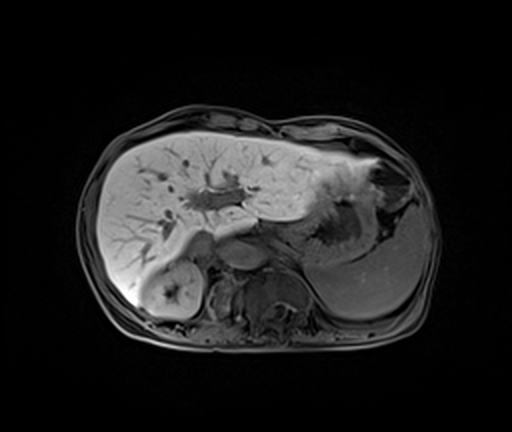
Gd-EOB-DTPA MRI, hepatobiliary phase, before liver resection, axial image.
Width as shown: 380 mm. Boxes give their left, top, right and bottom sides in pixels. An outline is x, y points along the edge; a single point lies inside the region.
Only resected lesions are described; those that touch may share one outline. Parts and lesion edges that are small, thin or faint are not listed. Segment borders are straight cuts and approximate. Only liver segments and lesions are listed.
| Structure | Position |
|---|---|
| S1 | outline (226, 206) (243, 206) (255, 216) (255, 223) (245, 229) (238, 229) (221, 237) (216, 237) (213, 233) (202, 229) (202, 214) (204, 212) (219, 210) |
| S2 | outline (230, 136) (279, 140) (315, 148) (320, 152) (337, 152) (356, 160) (369, 160) (371, 163) (355, 181) (338, 179) (335, 183) (326, 183) (301, 217) (266, 219) (256, 217) (242, 205) (246, 199) (246, 190) (238, 185) |
| S4 | outline (184, 132) (229, 134) (237, 181) (227, 187) (208, 189) (186, 144) (180, 137) (180, 134) |
| S7 | outline (106, 176) (197, 230) (187, 238) (175, 257) (156, 269) (143, 282) (137, 303) (132, 303) (114, 285) (106, 271) (106, 264) (98, 245) (98, 208) |
| S8 | outline (172, 134) (179, 134) (207, 186) (205, 191) (195, 194) (195, 207) (203, 212) (201, 229) (190, 227) (108, 175) (114, 162) (128, 150) |
No resected lesion lies on this slice.